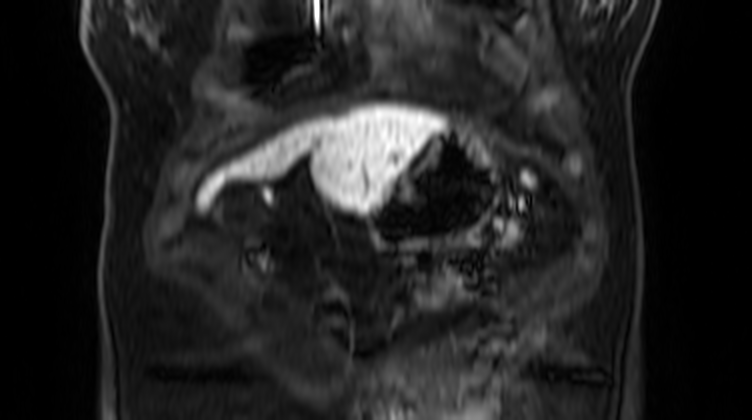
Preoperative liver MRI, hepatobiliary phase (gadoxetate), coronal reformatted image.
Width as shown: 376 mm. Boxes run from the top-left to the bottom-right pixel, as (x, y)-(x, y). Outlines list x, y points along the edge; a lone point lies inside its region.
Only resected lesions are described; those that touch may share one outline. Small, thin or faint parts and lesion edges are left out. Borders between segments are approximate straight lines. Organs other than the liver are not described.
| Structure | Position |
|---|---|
| segment II | (378, 121) |
| segment III | (355, 174) |
| segment IV | (266, 163) |